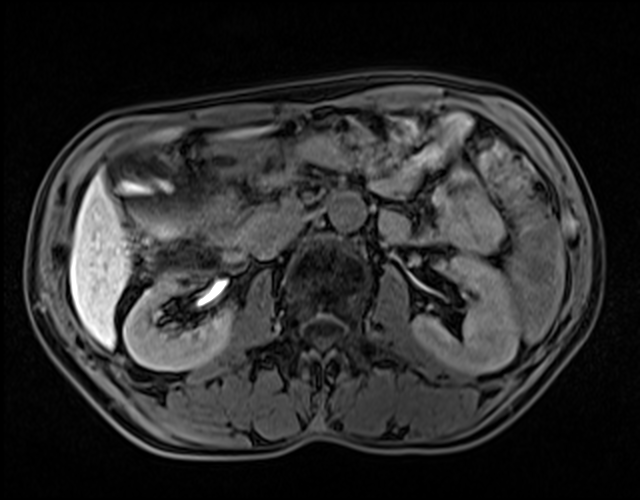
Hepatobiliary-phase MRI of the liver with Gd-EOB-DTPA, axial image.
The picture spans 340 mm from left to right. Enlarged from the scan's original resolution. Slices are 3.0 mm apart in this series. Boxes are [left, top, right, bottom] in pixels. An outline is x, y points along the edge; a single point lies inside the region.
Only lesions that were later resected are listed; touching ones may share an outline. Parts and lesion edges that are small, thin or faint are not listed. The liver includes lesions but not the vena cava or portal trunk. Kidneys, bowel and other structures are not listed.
The liver is seen at outline 100,164 107,166 103,189 115,210 127,250 127,277 113,308 115,339 111,351 84,325 72,295 72,252 78,216. Spleen: outline 534,216 547,220 557,232 563,252 563,289 549,325 539,337 528,339 526,330 522,329 516,276 510,264 520,257 522,236. The right paraspinal muscle group is seen at outline 272,370 282,384 307,372 309,407 297,420 297,429 287,435 264,439 255,427 192,435 168,417 168,396 174,390 223,388 242,372 249,372 253,384 256,374. The left paraspinal muscle group lies at outline 378,368 409,374 426,386 471,386 477,390 473,413 445,433 416,433 393,417 379,433 348,429 330,407 338,378 353,372 369,380.